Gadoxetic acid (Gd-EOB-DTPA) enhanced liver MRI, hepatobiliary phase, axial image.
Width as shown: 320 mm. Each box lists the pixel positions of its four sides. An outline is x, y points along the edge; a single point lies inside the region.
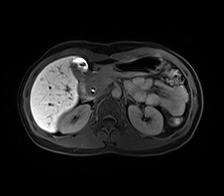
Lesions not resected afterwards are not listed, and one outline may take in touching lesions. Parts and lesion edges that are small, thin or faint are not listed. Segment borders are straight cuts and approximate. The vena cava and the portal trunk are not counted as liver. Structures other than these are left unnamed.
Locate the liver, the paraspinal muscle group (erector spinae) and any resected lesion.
Liver: outline (63, 58) (69, 58) (69, 68) (77, 81) (76, 101) (71, 107) (64, 111) (57, 118) (55, 130) (49, 131) (39, 126) (33, 116) (30, 105) (31, 91) (35, 80) (42, 70) (49, 64). The right paraspinal muscle group (erector spinae) lies at outline (89, 130) (91, 130) (95, 135) (100, 131) (105, 133) (107, 139) (102, 142) (103, 145) (101, 147) (73, 146) (60, 141) (66, 138) (75, 138). Left paraspinal muscle group (erector spinae): outline (127, 130) (131, 130) (139, 136) (144, 137) (148, 140) (159, 140) (163, 142) (161, 144) (144, 148) (117, 147) (116, 146) (118, 144) (112, 139) (113, 133) (120, 133) (123, 135).